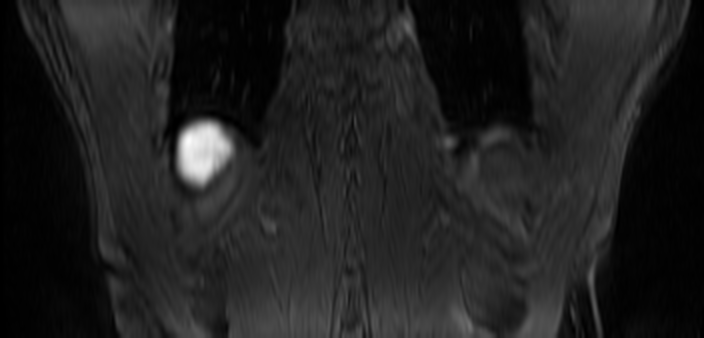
Liver MRI in the hepatobiliary phase after gadoxetic acid, coronal reconstruction from the axial series.
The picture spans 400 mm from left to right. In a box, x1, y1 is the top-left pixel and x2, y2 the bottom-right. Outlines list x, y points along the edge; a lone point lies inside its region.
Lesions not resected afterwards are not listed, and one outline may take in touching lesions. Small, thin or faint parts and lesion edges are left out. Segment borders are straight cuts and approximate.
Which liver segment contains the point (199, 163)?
Segment VI (right posterior section, inferior).
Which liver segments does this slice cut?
Segments VI and VII.